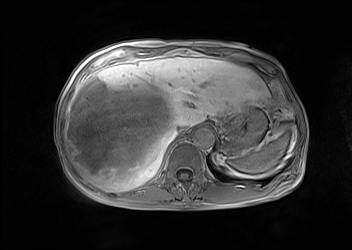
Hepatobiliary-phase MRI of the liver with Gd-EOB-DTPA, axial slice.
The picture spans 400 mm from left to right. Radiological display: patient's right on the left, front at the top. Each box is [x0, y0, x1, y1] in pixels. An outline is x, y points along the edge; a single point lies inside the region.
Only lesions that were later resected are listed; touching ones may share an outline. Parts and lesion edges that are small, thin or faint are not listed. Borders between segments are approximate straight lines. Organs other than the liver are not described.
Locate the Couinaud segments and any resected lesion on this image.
Segment I is seen at outline 187,106 196,108 203,112 206,115 205,119 193,126 179,125 177,118 183,109. Segment II is seen at outline 191,57 224,61 251,71 257,75 266,86 270,100 264,103 249,101 227,114 206,114 200,109 193,106. Segment IV is seen at outline 178,57 190,57 192,93 192,106 187,105 178,115 120,64. Segment VII is seen at outline 174,127 177,127 176,134 165,148 156,173 144,183 130,189 107,191 98,187 78,171 67,152 68,149 75,147 105,143. Segment VIII is seen at outline 117,64 119,64 177,115 177,126 67,149 64,139 64,122 67,107 76,90 80,84 93,73. The lesion lies at outline 92,74 99,75 110,89 144,87 154,90 161,94 170,105 171,123 169,127 156,140 149,158 130,181 120,182 90,177 75,160 70,149 68,127 71,106 81,86, located in segment VIII with extension into segment VII, 130 mm across on this slice, hypointense to the surrounding liver.